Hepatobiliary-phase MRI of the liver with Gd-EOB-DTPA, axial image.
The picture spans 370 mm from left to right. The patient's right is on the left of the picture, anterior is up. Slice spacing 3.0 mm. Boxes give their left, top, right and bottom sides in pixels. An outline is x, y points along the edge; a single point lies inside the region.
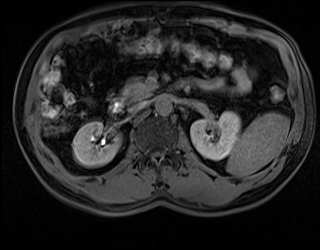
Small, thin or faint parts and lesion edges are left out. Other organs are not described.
The spleen is seen at outline (268, 114) (281, 116) (287, 123) (287, 133) (280, 147) (268, 160) (249, 173) (237, 174) (230, 172) (228, 168) (229, 157) (240, 138) (242, 137) (244, 131) (253, 122) (261, 117) (267, 116). Right paraspinal musculature: outline (146, 167) (154, 170) (156, 174) (155, 182) (150, 184) (153, 190) (146, 198) (136, 198) (133, 202) (104, 201) (86, 192) (86, 182) (95, 181) (103, 185) (107, 178) (118, 176) (129, 169) (140, 174). Left paraspinal musculature: outline (164, 167) (170, 167) (177, 171) (181, 168) (195, 169) (213, 181) (218, 178) (222, 178) (236, 186) (241, 184) (242, 189) (237, 194) (220, 200) (198, 201) (180, 196) (176, 197) (167, 192) (171, 187) (162, 178) (161, 170).